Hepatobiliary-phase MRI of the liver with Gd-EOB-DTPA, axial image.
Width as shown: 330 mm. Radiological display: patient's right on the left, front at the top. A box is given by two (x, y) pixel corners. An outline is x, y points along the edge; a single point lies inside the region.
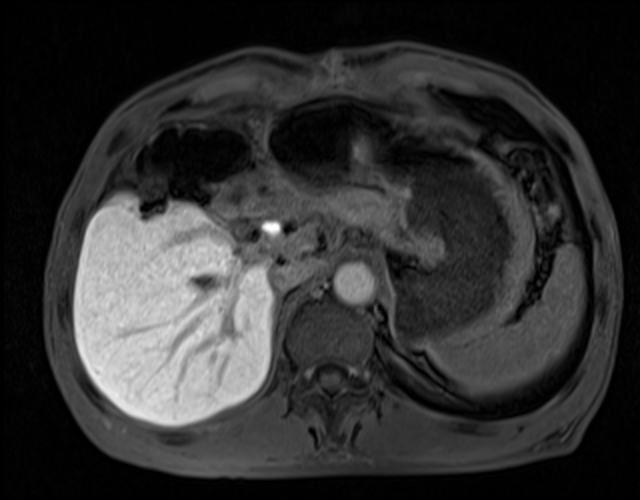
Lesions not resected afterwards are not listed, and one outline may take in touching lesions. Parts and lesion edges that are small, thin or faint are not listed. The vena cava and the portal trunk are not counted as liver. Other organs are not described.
The liver lies at (72, 192)-(273, 425). The spleen is seen at outline (568, 246) (579, 254) (581, 311) (561, 351) (539, 373) (513, 387) (484, 391) (458, 381) (440, 367) (430, 353) (434, 346) (477, 344) (490, 334) (519, 324) (532, 306) (541, 304) (544, 288) (556, 271) (558, 254).
This slice passes through no resected lesion.